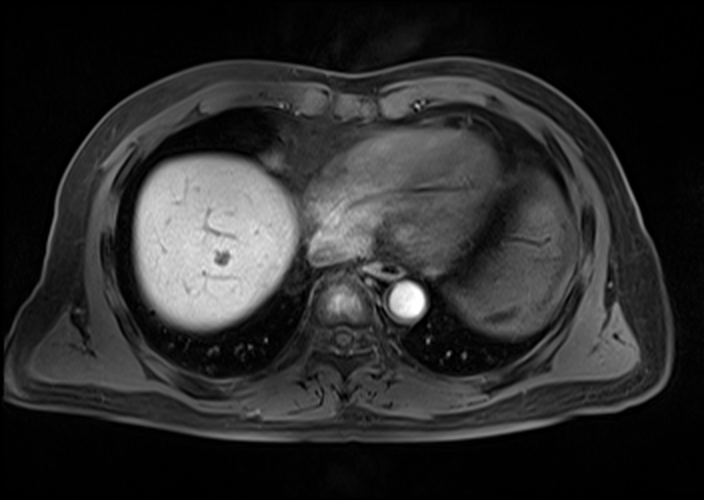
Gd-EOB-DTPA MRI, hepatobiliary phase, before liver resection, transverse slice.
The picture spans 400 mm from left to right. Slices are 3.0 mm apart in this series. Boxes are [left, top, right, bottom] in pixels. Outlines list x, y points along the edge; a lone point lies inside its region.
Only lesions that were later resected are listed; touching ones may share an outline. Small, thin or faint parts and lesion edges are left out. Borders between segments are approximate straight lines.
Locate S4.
Outline 204,154 245,160 257,166 283,190 297,218 295,249 162,169 172,160.
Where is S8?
Outline 158,170 165,170 291,248 293,257 283,275 195,291 146,295 136,271 136,210 148,178.
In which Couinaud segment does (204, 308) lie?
S7.
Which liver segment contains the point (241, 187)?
S4.
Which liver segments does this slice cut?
S4, S7 and S8.